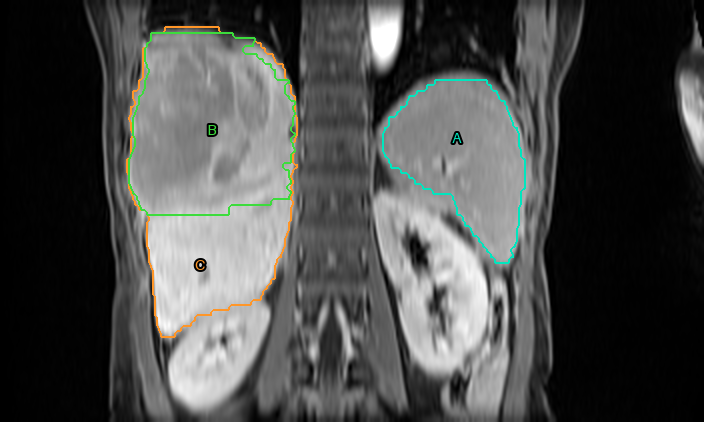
Preoperative liver MRI, hepatobiliary phase (gadoxetate), coronal reconstruction from the axial series, with regions outlined and lettered.
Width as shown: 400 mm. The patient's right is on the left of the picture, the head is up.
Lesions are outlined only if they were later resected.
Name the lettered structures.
A: spleen
B: lesion (later resected)
C: liver